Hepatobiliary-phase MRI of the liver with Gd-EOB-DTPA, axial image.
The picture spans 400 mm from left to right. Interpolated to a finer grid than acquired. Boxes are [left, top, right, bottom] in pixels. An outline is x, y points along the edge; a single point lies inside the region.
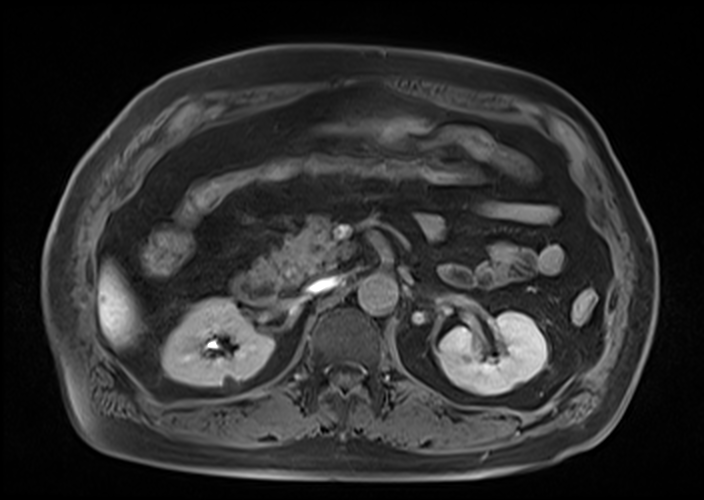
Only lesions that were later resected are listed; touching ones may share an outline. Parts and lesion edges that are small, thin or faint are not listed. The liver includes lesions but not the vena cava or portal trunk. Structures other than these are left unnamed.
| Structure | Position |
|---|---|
| liver | [98, 254, 137, 347] |
| right paraspinal musculature | [172, 398, 335, 445] |
| left paraspinal musculature | [348, 406, 511, 451] |